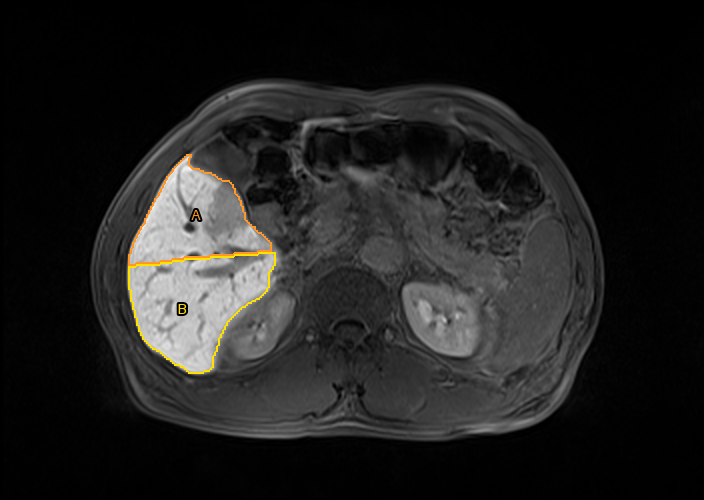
Hepatobiliary-phase MRI of the liver with Gd-EOB-DTPA, axial image, with lettered outlines.
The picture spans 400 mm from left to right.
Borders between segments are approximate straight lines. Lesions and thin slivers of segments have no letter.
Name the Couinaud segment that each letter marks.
A: segment V
B: segment VI